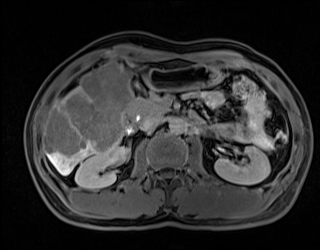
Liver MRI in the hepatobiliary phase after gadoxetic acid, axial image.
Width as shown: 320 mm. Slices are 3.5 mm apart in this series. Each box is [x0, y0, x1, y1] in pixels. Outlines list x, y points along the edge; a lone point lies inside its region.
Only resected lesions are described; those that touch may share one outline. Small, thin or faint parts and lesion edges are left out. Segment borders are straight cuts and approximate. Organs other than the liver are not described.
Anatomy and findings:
- Couinaud segment V: outline 112,61 116,61 121,65 123,63 125,69 133,74 130,81 130,89 133,93 133,97 124,117 123,133 120,140 42,142 43,130 56,103 76,89 80,84 81,78 85,74
- Couinaud segment VI: outline 83,142 119,142 105,152 94,153 83,158 68,174 62,174 55,168 42,146 42,143
- Lesion: outline 112,61 123,63 133,74 133,95 119,140 105,152 94,150 88,140 84,149 69,158 58,151 47,153 42,133 53,109 82,87 85,75; lying in Couinaud segment V, partly also Couinaud segment VI; measuring 118 mm on this slice; hypointense relative to the liver